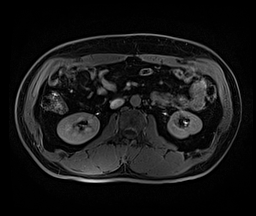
Liver MRI in the hepatobiliary phase after gadoxetic acid, axial image.
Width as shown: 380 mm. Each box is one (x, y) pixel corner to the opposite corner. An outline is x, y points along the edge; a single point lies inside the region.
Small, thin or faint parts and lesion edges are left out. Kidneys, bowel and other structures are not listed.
{"right paraspinal muscle group (erector spinae)": "outline 105,145 126,148 124,155 117,160 118,167 115,169 92,172 71,167 67,163 67,160 76,153 85,152 88,159 89,150", "left paraspinal muscle group (erector spinae)": "outline 146,146 156,150 165,150 165,152 162,154 164,159 169,152 181,153 183,155 182,166 177,170 160,174 150,174 148,172 134,170 131,166 129,151 133,147 142,150"}